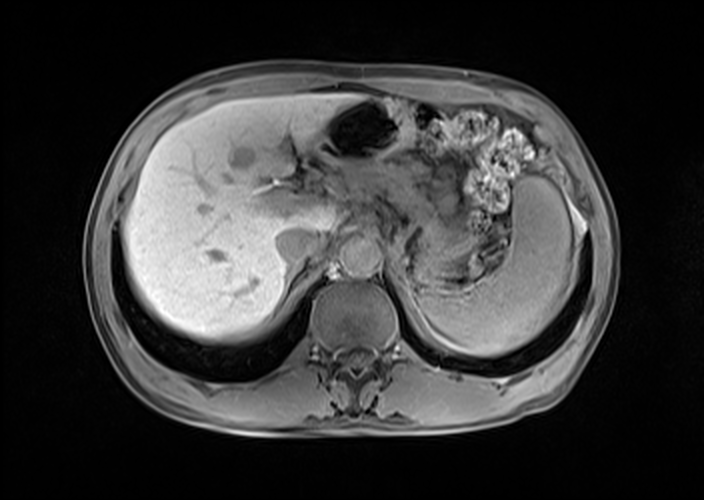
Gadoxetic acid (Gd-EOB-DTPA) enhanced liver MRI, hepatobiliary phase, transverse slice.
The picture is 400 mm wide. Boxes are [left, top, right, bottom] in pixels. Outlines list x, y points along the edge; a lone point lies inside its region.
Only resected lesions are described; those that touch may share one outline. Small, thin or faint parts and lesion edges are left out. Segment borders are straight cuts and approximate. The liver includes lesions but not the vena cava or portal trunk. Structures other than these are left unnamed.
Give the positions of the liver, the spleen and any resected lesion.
The liver is seen at [124, 92, 367, 339]. The spleen occupies outline 530,176 551,182 561,198 569,226 563,281 545,313 523,337 489,351 476,351 436,327 420,304 424,298 471,296 506,265 514,239 516,188. Focal liver lesion: [228, 146, 255, 167], located in segment IV, 16 mm across on this slice, hypointense to the surrounding liver.